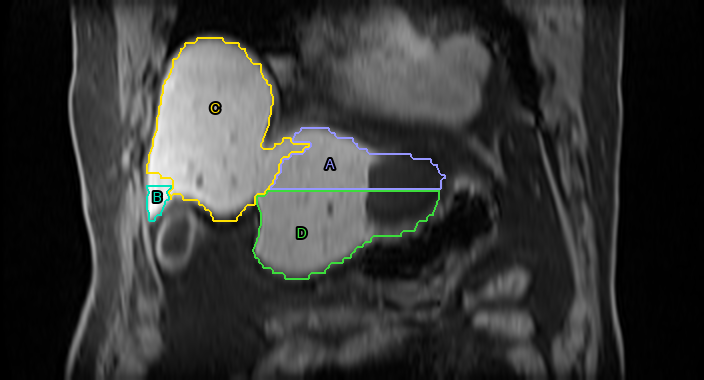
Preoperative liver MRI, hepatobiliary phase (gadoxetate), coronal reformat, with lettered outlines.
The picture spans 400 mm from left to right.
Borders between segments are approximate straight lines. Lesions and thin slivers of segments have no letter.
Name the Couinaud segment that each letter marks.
A: segment II
B: segment V
C: segment IV
D: segment III